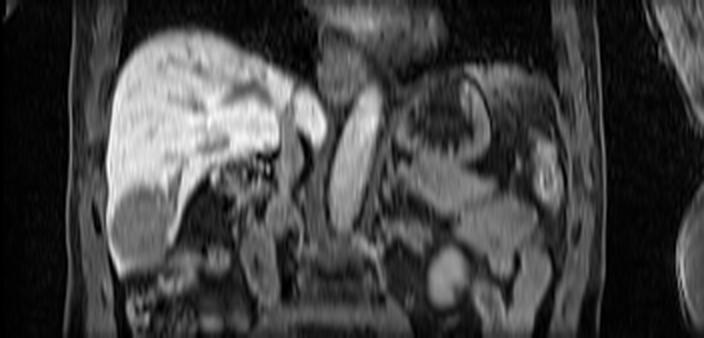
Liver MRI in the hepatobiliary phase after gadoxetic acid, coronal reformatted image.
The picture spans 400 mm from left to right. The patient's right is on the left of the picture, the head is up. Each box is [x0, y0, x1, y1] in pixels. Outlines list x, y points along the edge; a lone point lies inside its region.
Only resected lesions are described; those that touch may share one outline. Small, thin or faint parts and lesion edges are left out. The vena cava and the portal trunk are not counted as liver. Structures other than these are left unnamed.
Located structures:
- Liver: outline 183,26 200,26 203,32 224,37 247,58 286,74 293,85 287,120 272,152 223,157 201,173 199,183 187,196 177,223 179,230 163,262 156,268 129,268 125,278 119,279 106,230 108,186 104,172 114,91 126,59 141,42 157,32 180,32 and outline 301,90 310,90 325,112 327,130 317,146 310,136 304,135 296,120 296,96
- Lesion: outline 135,185 152,185 155,190 160,190 163,199 169,202 167,215 173,217 175,223 169,228 169,252 152,268 123,268 128,260 112,246 110,228 114,207; 50 mm across on this slice; hypointense relative to the liver